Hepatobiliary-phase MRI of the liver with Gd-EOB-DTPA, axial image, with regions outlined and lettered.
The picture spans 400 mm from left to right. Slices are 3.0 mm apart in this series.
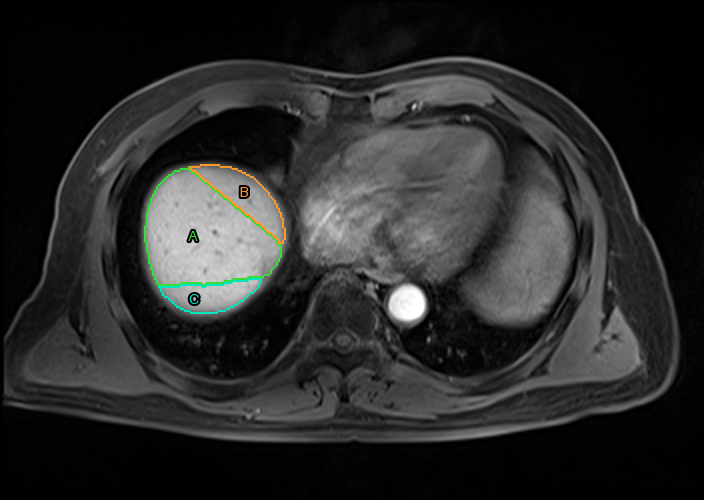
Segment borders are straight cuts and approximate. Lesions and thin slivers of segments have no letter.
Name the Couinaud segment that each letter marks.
A: segment VIII
B: segment IV
C: segment VII